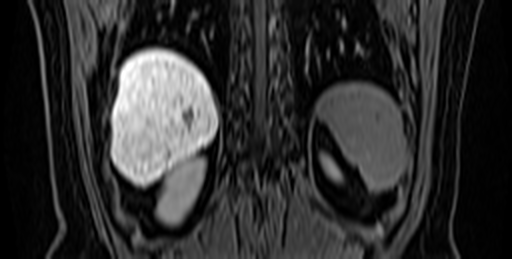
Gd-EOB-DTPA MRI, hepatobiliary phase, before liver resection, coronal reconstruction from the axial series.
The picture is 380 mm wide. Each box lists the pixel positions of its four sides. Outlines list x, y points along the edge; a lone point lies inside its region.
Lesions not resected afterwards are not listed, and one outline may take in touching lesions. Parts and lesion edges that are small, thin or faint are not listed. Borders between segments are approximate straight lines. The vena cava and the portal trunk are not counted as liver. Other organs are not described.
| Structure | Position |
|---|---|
| liver | left=112, top=49, right=217, bottom=185 |
| spleen | left=318, top=81, right=405, bottom=189 |
This slice passes through no resected lesion.